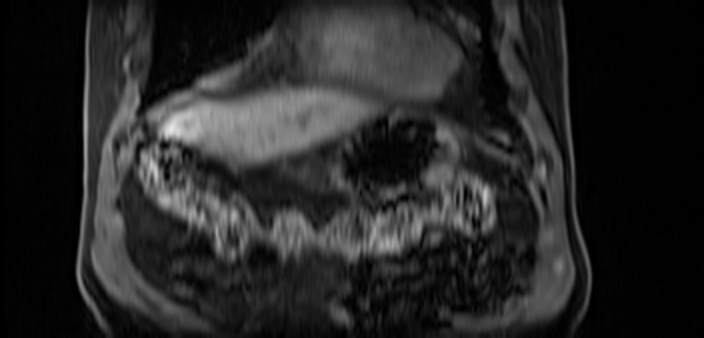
Preoperative liver MRI, hepatobiliary phase (gadoxetate), coronal reconstruction from the axial series.
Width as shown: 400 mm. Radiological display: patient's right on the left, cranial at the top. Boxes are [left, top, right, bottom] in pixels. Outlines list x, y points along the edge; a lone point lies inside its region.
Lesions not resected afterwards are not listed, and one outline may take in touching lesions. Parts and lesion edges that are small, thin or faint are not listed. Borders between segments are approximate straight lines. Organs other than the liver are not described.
Segment II lies at [220, 95, 373, 153]. Segment III is seen at [216, 153, 291, 163]. Segment IV lies at [158, 100, 231, 153].
No resected lesion lies on this slice.